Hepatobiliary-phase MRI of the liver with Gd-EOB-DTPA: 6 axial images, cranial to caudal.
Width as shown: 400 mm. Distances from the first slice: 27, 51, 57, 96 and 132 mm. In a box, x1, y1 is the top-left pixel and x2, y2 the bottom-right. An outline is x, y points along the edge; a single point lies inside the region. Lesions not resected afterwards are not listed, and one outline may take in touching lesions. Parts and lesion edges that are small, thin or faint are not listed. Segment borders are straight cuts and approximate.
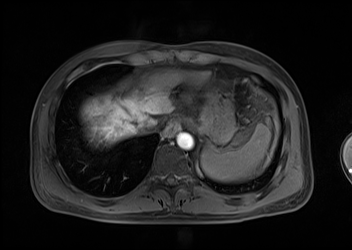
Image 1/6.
Shows segments II, IV and VIII.
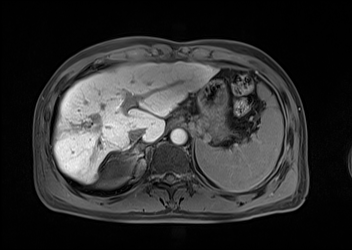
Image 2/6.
Shows segments I, II, IV, VII and VIII. Liver lesion at x1=91 y1=112 x2=101 y2=122, located in segment VIII, longest diameter 13 mm here, darker than the surrounding parenchyma.
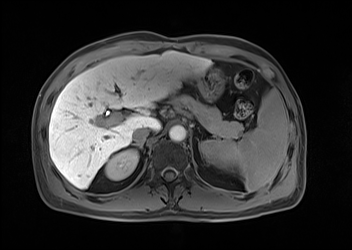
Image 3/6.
Shows segments I, III, IV, V and VI.
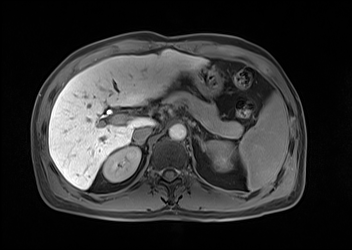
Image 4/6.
Shows segments I, III, IV, V and VI.
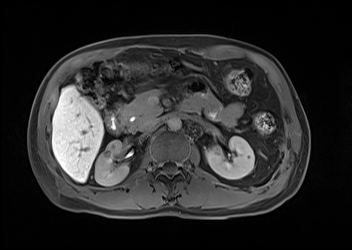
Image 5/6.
Shows segments V and VI.
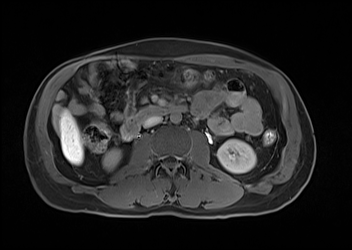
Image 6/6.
Shows the liver.
Impression: liver lesion in segment VIII, up to 13 mm across; later resected.